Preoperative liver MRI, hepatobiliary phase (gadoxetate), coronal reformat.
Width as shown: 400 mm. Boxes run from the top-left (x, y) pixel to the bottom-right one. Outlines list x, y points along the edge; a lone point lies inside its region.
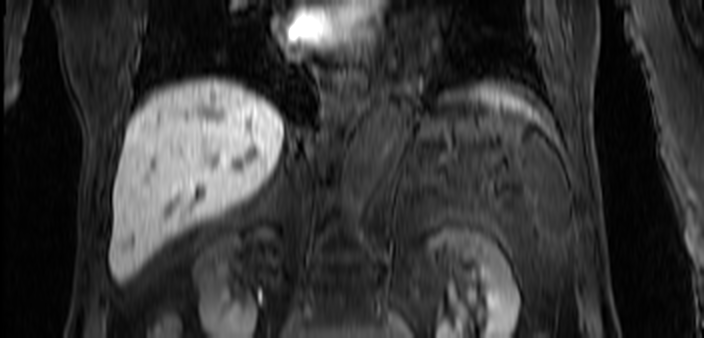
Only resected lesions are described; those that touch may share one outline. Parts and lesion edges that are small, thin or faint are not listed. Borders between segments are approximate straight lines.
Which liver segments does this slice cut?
S2, S6, S7 and S8.
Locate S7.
(116, 79) to (283, 179).
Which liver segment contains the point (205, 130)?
S7.
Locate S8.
Outline 147,100 153,101 151,114 147,117 147,120 143,122 143,125 138,131 131,131 129,135 126,136 134,112 140,111 146,104.